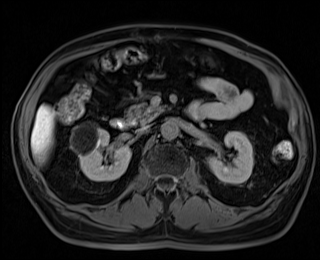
Hepatobiliary-phase MRI of the liver with Gd-EOB-DTPA, axial image.
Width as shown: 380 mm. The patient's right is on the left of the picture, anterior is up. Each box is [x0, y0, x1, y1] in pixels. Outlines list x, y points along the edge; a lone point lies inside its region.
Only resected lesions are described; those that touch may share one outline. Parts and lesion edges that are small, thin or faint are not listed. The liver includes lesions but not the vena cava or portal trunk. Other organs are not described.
The liver is seen at [30, 103, 53, 166]. Right paraspinal muscle group: [95, 194, 162, 228]. Left paraspinal muscle group: [170, 196, 238, 229].
This slice passes through no resected lesion.